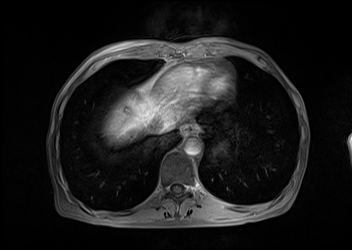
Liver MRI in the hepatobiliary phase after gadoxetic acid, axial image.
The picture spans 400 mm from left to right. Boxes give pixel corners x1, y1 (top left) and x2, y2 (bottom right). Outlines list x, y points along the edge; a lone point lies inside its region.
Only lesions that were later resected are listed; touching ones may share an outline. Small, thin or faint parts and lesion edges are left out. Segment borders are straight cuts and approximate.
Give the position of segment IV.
Outline 145,97 152,97 154,99 155,113 154,113 153,115 137,99 140,98 144,98.
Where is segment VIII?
Outline 121,98 136,99 152,115 152,117 149,123 138,133 137,136 134,137 127,144 114,148 103,143 101,130 105,116 111,107 117,103.
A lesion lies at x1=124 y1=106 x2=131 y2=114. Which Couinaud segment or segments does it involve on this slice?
Segment VIII.
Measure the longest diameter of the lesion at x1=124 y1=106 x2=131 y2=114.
About 11 mm.
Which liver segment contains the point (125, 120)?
Segment VIII.
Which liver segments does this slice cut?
Segments IV and VIII.